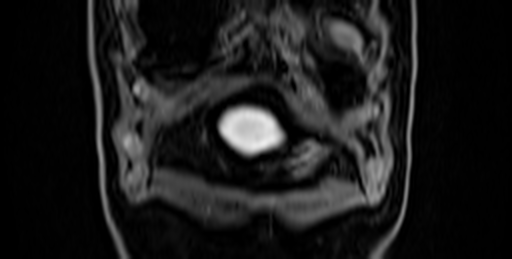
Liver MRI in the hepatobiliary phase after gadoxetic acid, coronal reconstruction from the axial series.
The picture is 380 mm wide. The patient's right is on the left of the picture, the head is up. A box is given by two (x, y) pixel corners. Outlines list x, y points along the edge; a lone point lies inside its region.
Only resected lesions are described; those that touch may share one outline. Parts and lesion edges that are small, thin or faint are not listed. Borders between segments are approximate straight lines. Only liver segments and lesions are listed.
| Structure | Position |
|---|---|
| segment III (left lateral section, inferior) | outline (243, 105) (248, 109) (264, 109) (275, 118) (283, 134) (278, 145) (262, 149) (260, 153) (241, 153) (222, 136) (220, 122) (224, 114) (229, 109) (241, 109) |
No resected lesion lies on this slice.